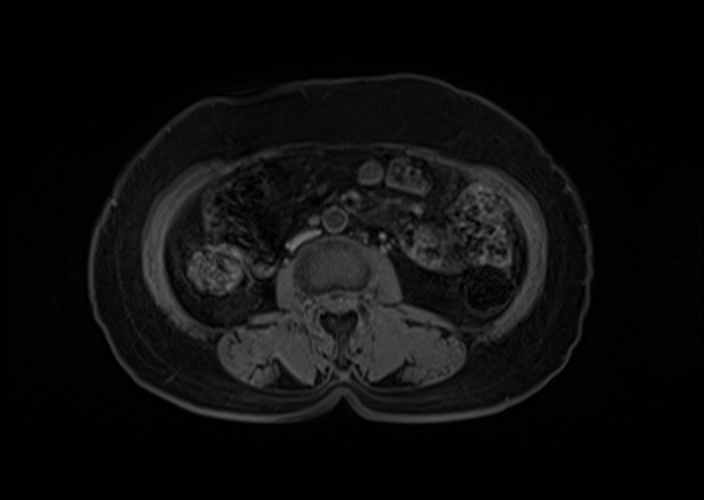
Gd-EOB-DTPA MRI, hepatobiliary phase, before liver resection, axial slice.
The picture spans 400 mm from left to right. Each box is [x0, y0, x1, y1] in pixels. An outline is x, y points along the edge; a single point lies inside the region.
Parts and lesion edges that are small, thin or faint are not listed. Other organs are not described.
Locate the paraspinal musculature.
The right paraspinal musculature is seen at outline 280,326 287,326 290,332 301,330 306,336 316,332 331,336 333,349 327,365 317,370 313,383 281,359 271,362 275,377 267,383 252,383 226,363 222,346 230,334 265,332. The left paraspinal musculature occupies outline 378,316 397,318 408,328 435,330 442,338 457,338 457,361 439,373 406,379 404,372 416,365 414,357 397,371 372,379 356,359 360,352 354,349 354,338 362,328 371,330.